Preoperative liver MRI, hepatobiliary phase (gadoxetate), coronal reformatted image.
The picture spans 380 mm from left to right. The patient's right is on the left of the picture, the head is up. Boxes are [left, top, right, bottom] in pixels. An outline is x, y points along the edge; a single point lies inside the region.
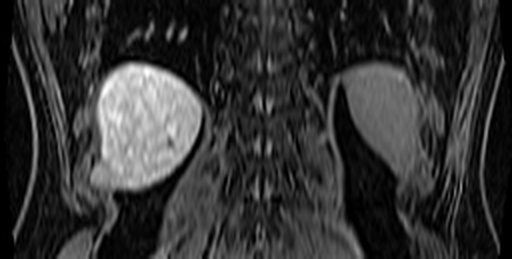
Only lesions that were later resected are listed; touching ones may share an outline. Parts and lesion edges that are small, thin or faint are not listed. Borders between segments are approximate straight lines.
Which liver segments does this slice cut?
Segments 6 and 7.
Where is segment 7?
Outline 122,65 149,65 151,69 161,69 163,73 170,73 182,81 193,96 102,96 108,78.
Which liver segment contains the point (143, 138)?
Segment 6.
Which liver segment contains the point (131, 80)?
Segment 7.